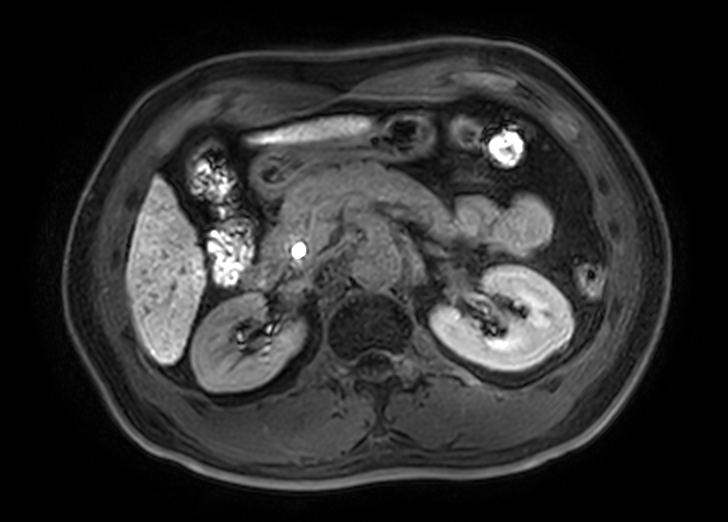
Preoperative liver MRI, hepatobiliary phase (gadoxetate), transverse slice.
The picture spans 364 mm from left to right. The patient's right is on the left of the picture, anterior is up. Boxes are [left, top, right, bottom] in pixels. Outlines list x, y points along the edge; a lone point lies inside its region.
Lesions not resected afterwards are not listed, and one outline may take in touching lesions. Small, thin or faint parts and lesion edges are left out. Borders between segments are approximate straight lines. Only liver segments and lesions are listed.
On this slice:
- S3: [256, 116, 367, 141]
- S5: [128, 178, 203, 279]
- S6: [128, 274, 203, 363]
No resected lesion lies on this slice.